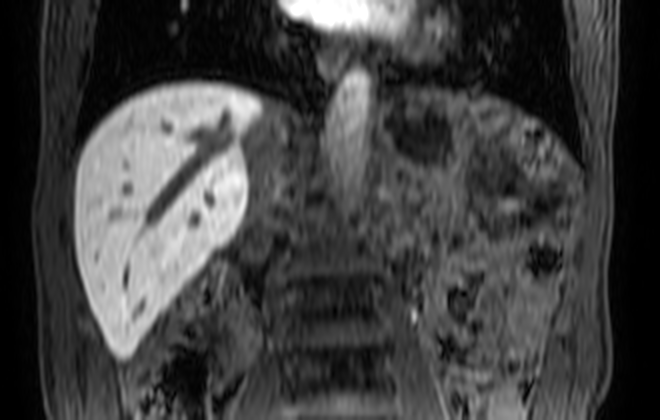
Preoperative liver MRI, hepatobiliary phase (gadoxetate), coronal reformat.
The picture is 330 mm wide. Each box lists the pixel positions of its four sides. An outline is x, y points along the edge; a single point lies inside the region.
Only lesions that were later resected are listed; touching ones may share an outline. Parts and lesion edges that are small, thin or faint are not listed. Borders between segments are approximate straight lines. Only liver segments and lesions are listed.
{"S5": "left=76, top=180, right=235, bottom=359", "S6": "outline (178, 180) (245, 180) (245, 206) (235, 230) (231, 231) (228, 227) (197, 227) (197, 224) (228, 224) (236, 217) (215, 215) (212, 209) (218, 205) (206, 199) (195, 199) (192, 195) (167, 195)", "S7": "outline (183, 80) (226, 84) (255, 101) (257, 110) (239, 137) (245, 179) (182, 179) (184, 161) (192, 145) (177, 143) (178, 131) (140, 114) (146, 110) (140, 105) (150, 104) (154, 98) (142, 92)", "S8": "outline (141, 92) (153, 98) (150, 103) (139, 105) (145, 109) (139, 114) (153, 124) (178, 132) (177, 144) (191, 145) (183, 161) (181, 179) (77, 179) (80, 157) (90, 137) (107, 116)"}
No resected lesion lies on this slice.